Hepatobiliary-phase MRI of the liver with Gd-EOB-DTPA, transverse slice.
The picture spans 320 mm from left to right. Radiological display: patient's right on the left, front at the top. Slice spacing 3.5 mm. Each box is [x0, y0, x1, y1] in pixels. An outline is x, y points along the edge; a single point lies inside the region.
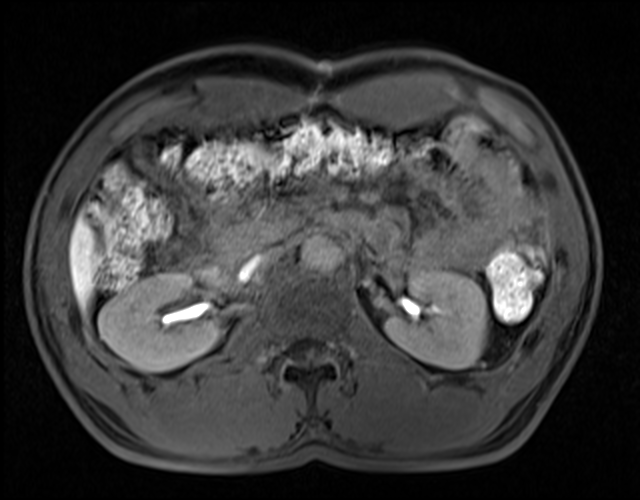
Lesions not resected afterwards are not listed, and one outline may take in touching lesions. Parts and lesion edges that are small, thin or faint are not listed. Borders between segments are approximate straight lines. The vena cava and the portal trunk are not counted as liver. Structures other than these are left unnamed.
The liver lies at outline 78,222 83,222 91,232 91,287 85,301 78,299 74,289 70,263 70,244. Right paraspinal muscle group (erector spinae): outline 244,370 261,374 263,389 270,400 277,400 286,386 301,394 303,409 287,441 268,447 265,453 260,453 255,445 214,453 184,451 154,433 148,408 156,390 182,380 201,380. Left paraspinal muscle group (erector spinae): outline 372,364 411,368 430,392 438,386 479,390 487,402 483,429 463,443 425,449 388,449 383,441 338,435 330,416 320,407 322,398 330,386 353,396 360,387 358,370.
No resected lesion lies on this slice.